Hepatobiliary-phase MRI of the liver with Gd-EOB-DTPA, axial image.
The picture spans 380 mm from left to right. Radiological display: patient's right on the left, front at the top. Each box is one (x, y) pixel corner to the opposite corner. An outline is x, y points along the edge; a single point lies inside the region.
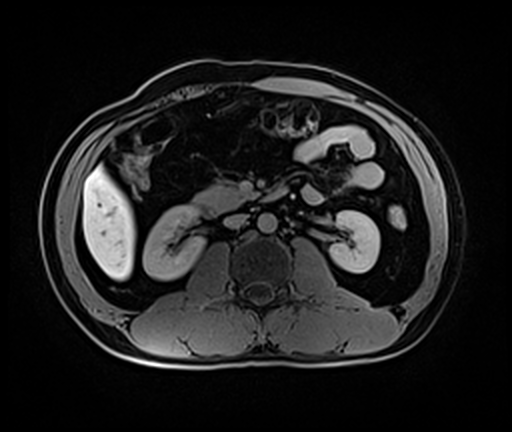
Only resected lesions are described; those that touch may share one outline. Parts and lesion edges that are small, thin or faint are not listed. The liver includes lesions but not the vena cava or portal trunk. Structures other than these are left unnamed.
Liver: outline 96,168 103,170 107,179 125,200 133,226 131,269 121,279 108,275 100,267 84,235 84,186 88,176. The right paraspinal muscle group (erector spinae) occupies outline 218,310 235,310 251,314 255,322 255,331 253,341 245,349 237,353 211,355 193,351 160,353 146,349 130,333 130,322 144,314. The left paraspinal muscle group (erector spinae) occupies outline 290,308 294,312 304,308 314,312 324,308 333,308 336,312 391,312 397,318 397,335 385,347 363,353 346,353 343,345 321,353 286,353 270,341 266,318 270,312 287,312.
No resected lesion lies on this slice.